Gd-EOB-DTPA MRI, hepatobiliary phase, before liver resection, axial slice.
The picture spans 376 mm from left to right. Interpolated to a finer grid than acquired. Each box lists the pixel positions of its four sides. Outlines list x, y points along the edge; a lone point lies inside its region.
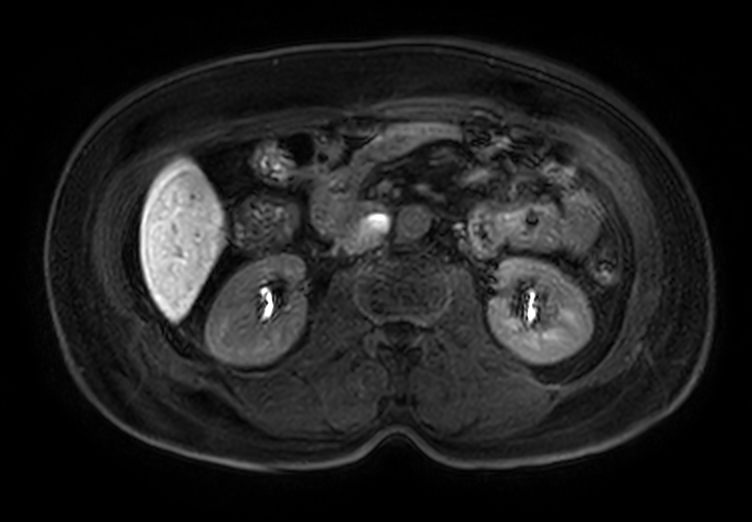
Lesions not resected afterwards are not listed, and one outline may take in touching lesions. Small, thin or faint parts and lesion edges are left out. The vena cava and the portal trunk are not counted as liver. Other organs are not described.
Liver: outline (178, 162) (193, 164) (207, 180) (221, 210) (221, 227) (217, 251) (203, 283) (187, 311) (172, 319) (162, 311) (146, 281) (140, 232) (154, 182). The right paraspinal muscle group (erector spinae) occupies outline (350, 352) (357, 352) (351, 360) (352, 380) (364, 360) (379, 362) (389, 374) (375, 419) (355, 431) (332, 429) (325, 419) (321, 421) (327, 431) (321, 435) (280, 431) (262, 423) (244, 403) (244, 388) (262, 376) (311, 376). The left paraspinal muscle group (erector spinae) lies at outline (444, 352) (486, 370) (523, 374) (541, 382) (549, 394) (543, 413) (507, 431) (479, 433) (476, 428) (498, 417) (495, 411) (459, 429) (448, 429) (426, 419) (410, 383) (410, 374) (416, 366) (437, 362).